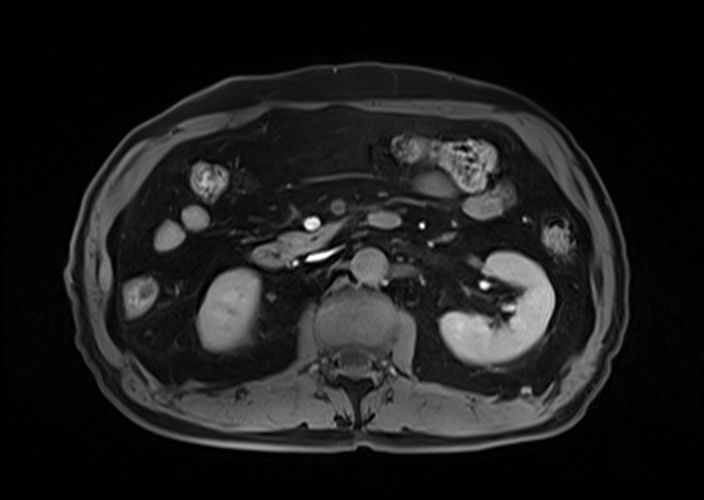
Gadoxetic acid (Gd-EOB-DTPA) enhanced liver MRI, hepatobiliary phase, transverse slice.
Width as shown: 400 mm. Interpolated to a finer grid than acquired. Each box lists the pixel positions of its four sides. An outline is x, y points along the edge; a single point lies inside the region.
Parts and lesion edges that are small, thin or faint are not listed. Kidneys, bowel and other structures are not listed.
The right paraspinal muscle group occupies left=186, top=382, right=349, bottom=429. The left paraspinal muscle group occupies left=360, top=386, right=531, bottom=433.